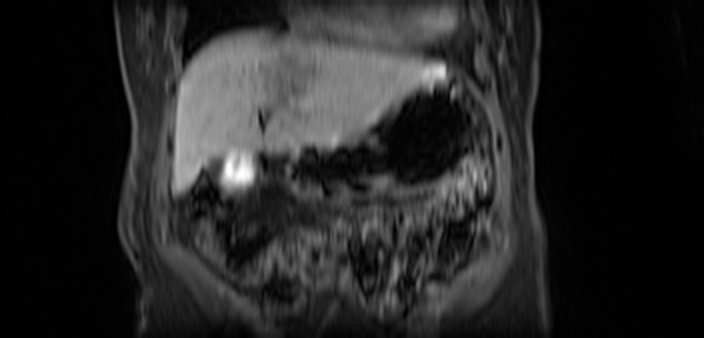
Gd-EOB-DTPA MRI, hepatobiliary phase, before liver resection, coronal reformatted image.
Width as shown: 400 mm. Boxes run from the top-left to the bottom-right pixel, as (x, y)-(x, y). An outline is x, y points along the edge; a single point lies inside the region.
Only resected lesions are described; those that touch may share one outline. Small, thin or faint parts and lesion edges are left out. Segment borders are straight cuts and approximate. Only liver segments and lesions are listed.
Located structures:
- Segment 2: (328, 76)
- Segment 3: (295, 128)
- Segment 4: (228, 84)
- Segment 5: (185, 165)
- Hepatic lesion: (250, 48)-(315, 110); lying in segment 4 with extension into segment 2; longest diameter 39 mm here; hypointense to the surrounding liver